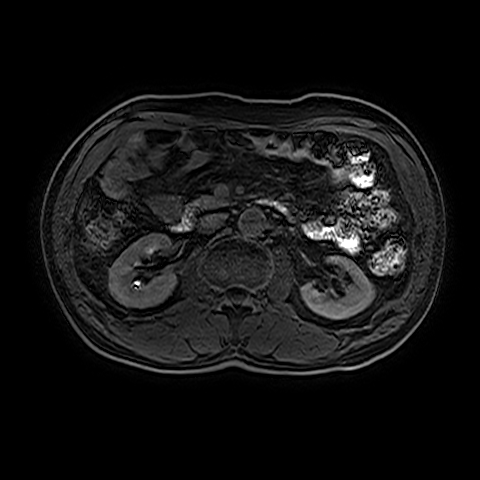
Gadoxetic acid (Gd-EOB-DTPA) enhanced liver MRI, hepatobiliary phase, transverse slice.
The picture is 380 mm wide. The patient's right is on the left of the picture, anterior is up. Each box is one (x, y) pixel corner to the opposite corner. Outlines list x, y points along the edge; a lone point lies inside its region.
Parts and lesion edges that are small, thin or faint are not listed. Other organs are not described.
{"right back muscle group (paraspinal)": "(128, 307) to (231, 357)", "left back muscle group (paraspinal)": "(242, 312) to (339, 361)"}